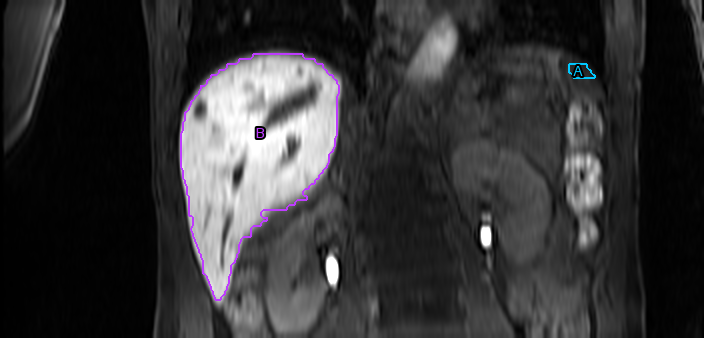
Liver MRI in the hepatobiliary phase after gadoxetic acid, coronal reconstruction from the axial series, with regions outlined and lettered.
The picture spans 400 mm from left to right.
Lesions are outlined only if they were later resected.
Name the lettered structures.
A: spleen
B: liver